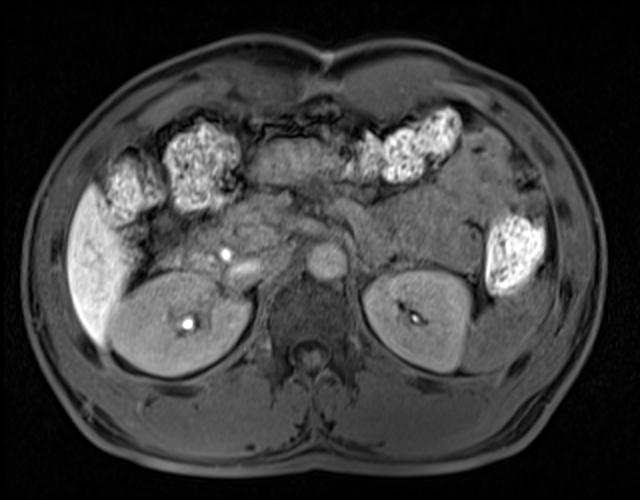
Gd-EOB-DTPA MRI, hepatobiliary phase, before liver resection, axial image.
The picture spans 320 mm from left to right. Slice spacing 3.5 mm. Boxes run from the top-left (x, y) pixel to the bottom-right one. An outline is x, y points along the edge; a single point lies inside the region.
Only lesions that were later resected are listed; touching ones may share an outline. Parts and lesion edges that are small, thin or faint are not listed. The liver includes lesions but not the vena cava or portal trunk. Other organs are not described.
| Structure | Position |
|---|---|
| liver | outline 90,188 95,190 97,207 117,238 123,264 121,289 107,316 101,341 96,341 80,321 68,283 70,230 78,204 |
| spleen | outline 536,282 549,284 551,299 529,337 497,367 470,369 466,365 466,342 470,341 472,324 498,304 515,306 523,302 |
| right back muscle group (paraspinal) | outline 236,380 265,380 270,392 297,384 305,392 297,431 265,449 254,449 250,443 243,451 231,455 198,455 162,443 148,429 146,412 154,402 178,396 197,398 212,384 |
| left back muscle group (paraspinal) | outline 374,370 393,372 424,396 473,388 491,404 497,423 483,435 435,451 386,453 383,439 336,435 336,422 322,409 322,390 329,384 355,394 362,372 |
This slice passes through no resected lesion.